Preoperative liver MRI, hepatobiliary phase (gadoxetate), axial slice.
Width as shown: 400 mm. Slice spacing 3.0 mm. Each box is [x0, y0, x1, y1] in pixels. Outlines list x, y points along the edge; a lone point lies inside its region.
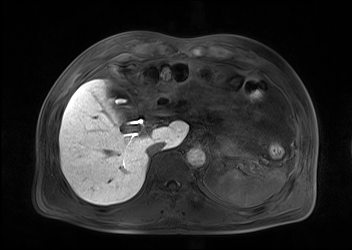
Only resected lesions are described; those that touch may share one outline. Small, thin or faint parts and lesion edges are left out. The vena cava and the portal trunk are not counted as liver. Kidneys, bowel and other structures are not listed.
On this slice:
- Liver: outline 94,80 106,83 105,97 119,117 119,131 127,138 148,138 155,129 168,126 174,121 182,121 188,126 183,139 173,147 164,148 162,142 150,144 145,149 147,161 138,190 125,200 108,204 94,203 81,197 66,178 61,165 59,135 64,112 75,92
- Spleen: [219, 169, 285, 205]